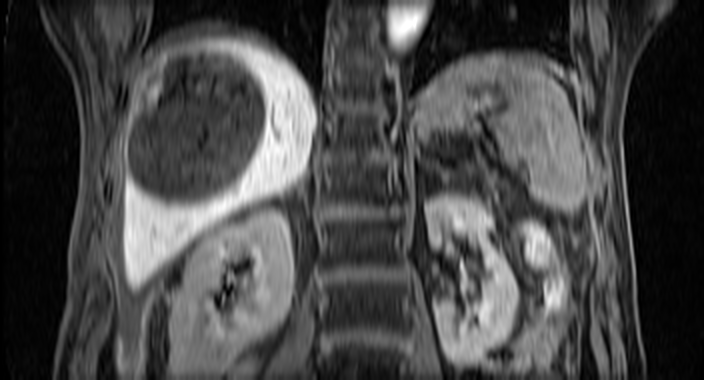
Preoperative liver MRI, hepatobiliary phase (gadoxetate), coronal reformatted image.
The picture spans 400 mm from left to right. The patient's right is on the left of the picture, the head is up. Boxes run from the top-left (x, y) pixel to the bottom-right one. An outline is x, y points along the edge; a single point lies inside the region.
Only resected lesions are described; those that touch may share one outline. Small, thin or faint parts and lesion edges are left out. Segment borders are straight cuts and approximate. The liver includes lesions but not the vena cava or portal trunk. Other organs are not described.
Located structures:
- Liver: outline 193,37 252,37 267,53 289,59 309,91 315,112 307,162 299,178 278,194 237,205 218,221 203,226 142,284 131,284 124,251 128,167 124,149 132,106 140,93 136,80 150,59 160,56 162,48 171,42 190,42
- Spleen: outline 481,58 526,63 563,91 581,154 581,199 572,210 553,210 537,200 522,159 504,146 496,128 506,96 497,84 494,89 480,83 440,88 447,74
- Liver lesion: outline 164,48 223,48 233,58 250,58 267,96 269,120 253,149 257,162 220,200 155,205 134,193 126,138 140,93 136,80 158,67; located in segment VII, extending into segment VI; 101 mm across on this slice; darker than the surrounding parenchyma